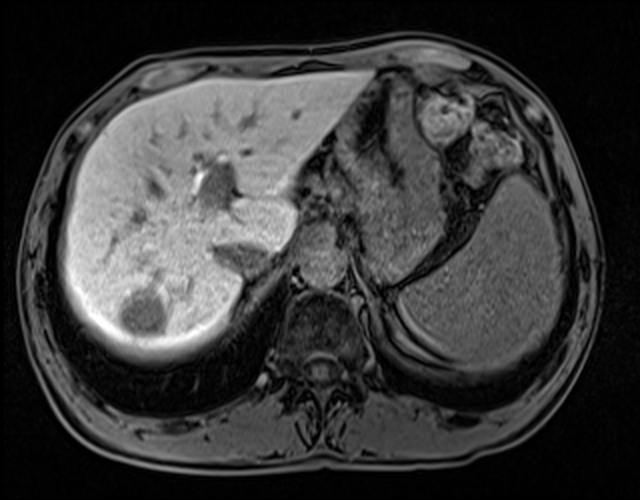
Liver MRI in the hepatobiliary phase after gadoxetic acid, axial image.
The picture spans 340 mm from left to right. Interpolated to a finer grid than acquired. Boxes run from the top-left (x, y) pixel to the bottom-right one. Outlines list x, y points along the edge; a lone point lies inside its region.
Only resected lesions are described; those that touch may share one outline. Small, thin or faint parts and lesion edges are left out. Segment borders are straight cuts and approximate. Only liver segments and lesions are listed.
Segment 1 lies at (218, 196) to (297, 251). Segment 2 is seen at (220, 70) to (373, 199). Segment 4 occupies outline 212,78 219,78 225,143 235,194 231,205 217,217 100,135 128,106. Segment 7 lies at (66, 250) to (241, 357). Segment 8 is seen at outline 100,136 213,214 223,243 215,249 66,261 66,214 74,182 84,156. The hepatic lesion occupies (118, 282) to (173, 341), located in segment 7, measuring 34 mm on this slice, hypointense to the surrounding liver.